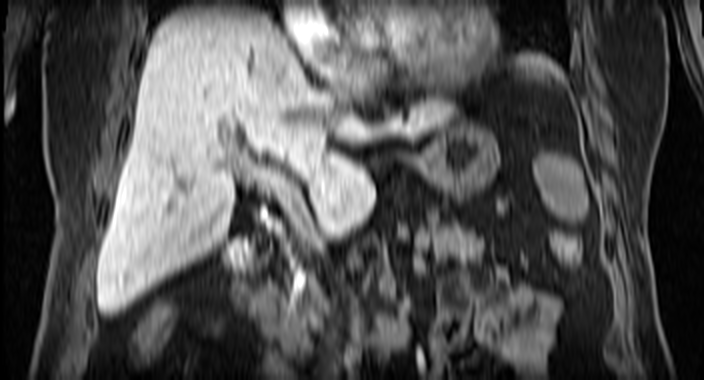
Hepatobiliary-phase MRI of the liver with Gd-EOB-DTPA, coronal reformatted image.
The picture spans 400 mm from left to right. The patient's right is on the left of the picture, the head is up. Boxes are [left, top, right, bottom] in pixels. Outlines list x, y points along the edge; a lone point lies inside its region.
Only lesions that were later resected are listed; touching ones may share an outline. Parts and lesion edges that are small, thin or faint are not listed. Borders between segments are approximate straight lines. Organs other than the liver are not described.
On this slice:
- Segment I (caudate lobe): (342, 196)
- Segment II (left lateral section, superior): (344, 126) and (426, 113)
- Segment IV (left medial section): (308, 137)
- Segment V (right anterior section, inferior): (156, 231)
- Segment VIII (right anterior section, superior): (221, 91)